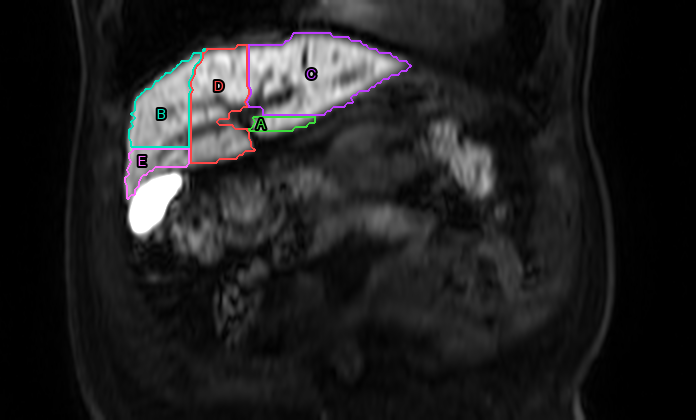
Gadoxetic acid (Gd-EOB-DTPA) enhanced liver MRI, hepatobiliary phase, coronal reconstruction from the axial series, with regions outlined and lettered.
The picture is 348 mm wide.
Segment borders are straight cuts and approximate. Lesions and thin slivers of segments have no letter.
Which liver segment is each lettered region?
A: segment III
B: segment VIII
C: segment II
D: segment IV
E: segment V